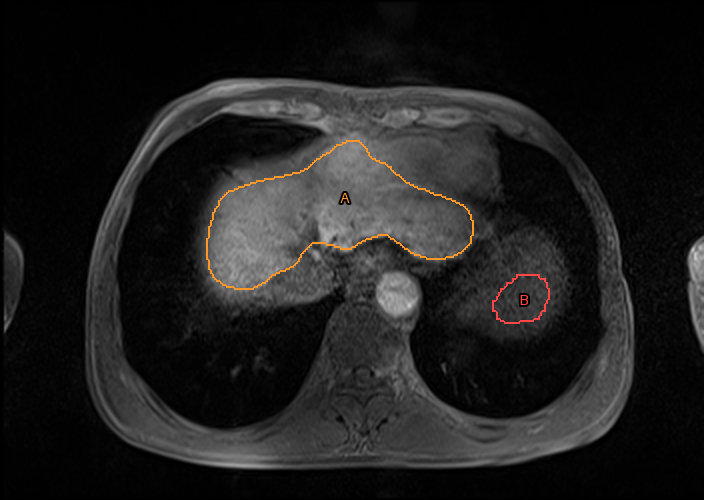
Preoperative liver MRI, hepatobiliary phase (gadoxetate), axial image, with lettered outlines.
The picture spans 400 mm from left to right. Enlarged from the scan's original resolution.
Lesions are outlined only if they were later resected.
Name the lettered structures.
A: liver
B: spleen